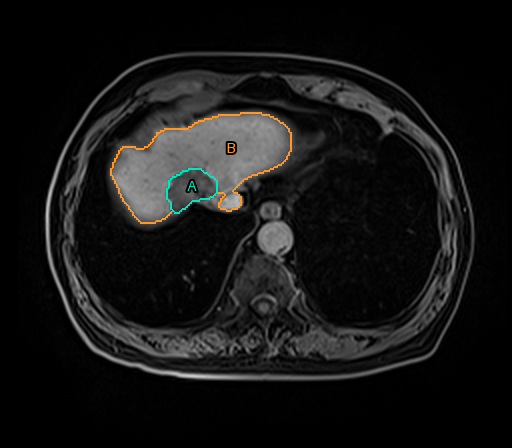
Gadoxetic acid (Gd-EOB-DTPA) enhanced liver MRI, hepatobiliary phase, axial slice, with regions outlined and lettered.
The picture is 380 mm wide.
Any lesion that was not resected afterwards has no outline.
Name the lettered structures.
A: liver lesion (later resected)
B: liver